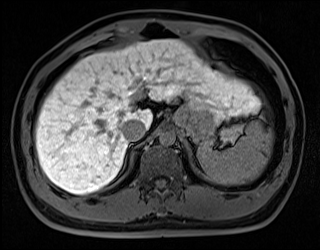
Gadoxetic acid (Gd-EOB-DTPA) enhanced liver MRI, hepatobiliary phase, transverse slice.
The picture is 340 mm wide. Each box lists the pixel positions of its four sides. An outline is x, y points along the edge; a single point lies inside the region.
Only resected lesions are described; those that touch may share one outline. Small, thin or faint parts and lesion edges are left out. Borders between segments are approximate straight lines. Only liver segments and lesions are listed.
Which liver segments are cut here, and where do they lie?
Segment I (caudate lobe) is seen at (145, 116). Segment II (left lateral section, superior) lies at (171, 68). Segment IV (left medial section) lies at (121, 70). Segment VII (right posterior section, superior): (80, 158). Segment VIII (right anterior section, superior) lies at (79, 97). The lesion occupies left=189, top=110, right=215, bottom=139, located in segment II, longest diameter 34 mm here, hypointense relative to the liver.